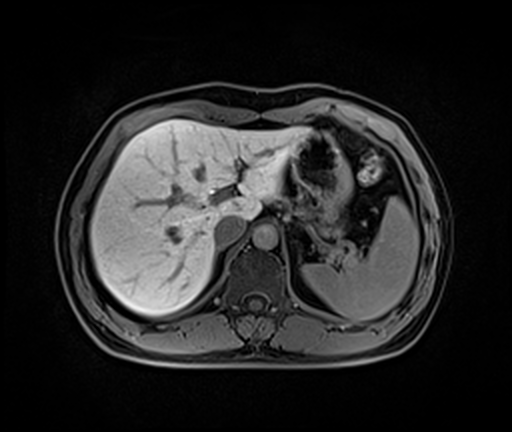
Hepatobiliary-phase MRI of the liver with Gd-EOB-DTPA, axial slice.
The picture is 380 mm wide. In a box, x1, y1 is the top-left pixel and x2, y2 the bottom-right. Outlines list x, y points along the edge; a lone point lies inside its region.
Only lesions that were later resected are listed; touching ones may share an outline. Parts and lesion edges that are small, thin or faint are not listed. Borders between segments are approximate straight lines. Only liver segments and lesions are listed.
On this slice:
- S1: x1=220 y1=194 x2=261 y2=219
- S3: x1=238 y1=126 x2=307 y2=201
- S4: outline 170,120 191,120 206,126 237,130 237,159 233,164 235,181 214,189 168,129 166,122
- S7: x1=92 y1=226 x2=213 y2=313
- S8: outline 158,124 167,126 183,151 213,186 209,201 219,206 221,216 213,228 213,233 185,229 92,225 96,204 120,154 138,134